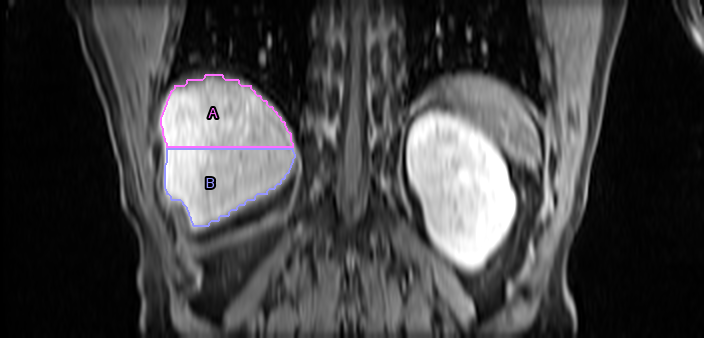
Hepatobiliary-phase MRI of the liver with Gd-EOB-DTPA, coronal reformatted image, with regions outlined and lettered.
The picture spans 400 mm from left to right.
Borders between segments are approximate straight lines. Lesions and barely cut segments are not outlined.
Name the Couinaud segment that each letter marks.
A: segment 7
B: segment 6